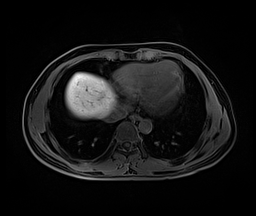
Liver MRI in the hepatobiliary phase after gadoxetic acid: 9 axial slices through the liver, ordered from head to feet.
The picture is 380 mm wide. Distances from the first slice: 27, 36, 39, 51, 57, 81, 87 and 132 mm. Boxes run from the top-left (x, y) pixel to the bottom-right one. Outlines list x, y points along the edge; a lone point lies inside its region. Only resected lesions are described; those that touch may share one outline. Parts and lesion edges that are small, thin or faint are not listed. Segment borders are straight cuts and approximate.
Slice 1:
Cuts segments IV and VIII.
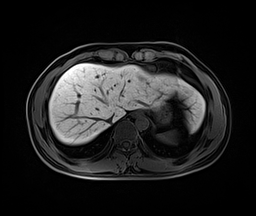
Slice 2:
Cuts segments I, II, IV, VII and VIII. Hepatic lesion 1 at (135, 72) to (146, 81), located in segment II, measuring 20 mm on this slice.
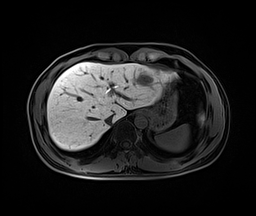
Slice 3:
Cuts segments I, II, IV, VII and VIII. Hepatic lesion 1 at (137, 75) to (153, 85), in segment II, 26 mm across on this slice, hypointense to the surrounding liver. Hepatic lesion 2 at (155, 70) to (159, 75), located in segment II, measuring 9 mm on this slice, hypointense to the surrounding liver.
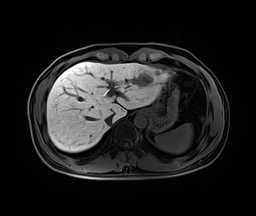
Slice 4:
Cuts segments I, II, IV, VII and VIII. Hepatic lesion 1 at (132, 74) to (153, 86), lying in segment II, longest diameter 33 mm here, darker than the surrounding parenchyma. Hepatic lesion 2 at (155, 71) to (159, 75), located in segment II, 8 mm across on this slice, hypointense to the surrounding liver. Hepatic lesion 3 at (168, 71) to (171, 74), in segment II, 6 mm across on this slice, darker than the surrounding parenchyma.
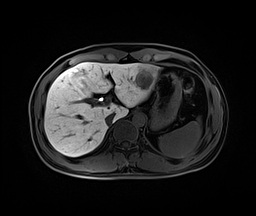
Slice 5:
Cuts segments I, III, IV, VII and VIII. Hepatic lesion 1 at (135, 71) to (153, 89), lying in segment III, 30 mm across on this slice, darker than the surrounding parenchyma.
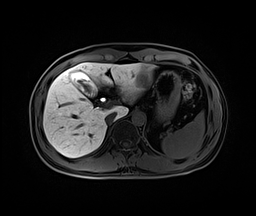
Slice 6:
Cuts segments I, III, IV, VII and VIII. Hepatic lesion 1 at (135, 71) to (152, 87), located in segment III, 29 mm across on this slice, hypointense to the surrounding liver.
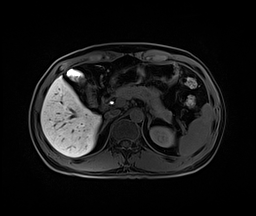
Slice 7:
Cuts segments V and VI.
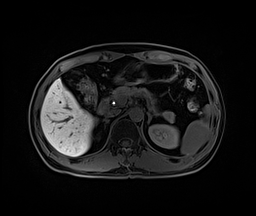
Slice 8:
Cuts segments V and VI.
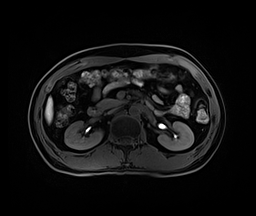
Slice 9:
Cuts the liver.
Summary: hepatic lesion 1 in segment III, partly also segment II, up to 33 mm across; hepatic lesion 2 in segment II, partly also segment III, up to 9 mm across; hepatic lesion 3 in segment II, up to 6 mm across; later resected.